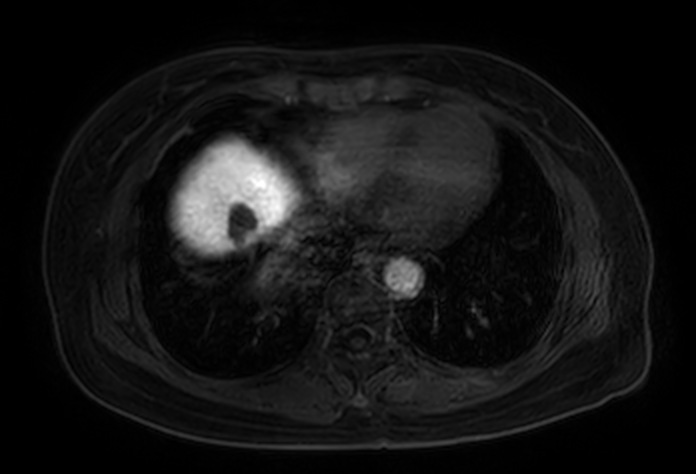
Preoperative liver MRI, hepatobiliary phase (gadoxetate): 6 axial images, cranial to caudal.
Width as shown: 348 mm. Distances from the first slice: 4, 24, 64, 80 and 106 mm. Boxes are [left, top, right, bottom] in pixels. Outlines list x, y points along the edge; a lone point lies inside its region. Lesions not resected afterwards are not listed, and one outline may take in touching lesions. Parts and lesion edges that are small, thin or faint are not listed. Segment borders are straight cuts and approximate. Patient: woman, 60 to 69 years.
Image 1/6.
Shows segments IV and VIII. Lesion at [228, 202, 259, 245], in segment VIII, extending into segment IV, measuring 22 mm on this slice, hypointense relative to the liver.
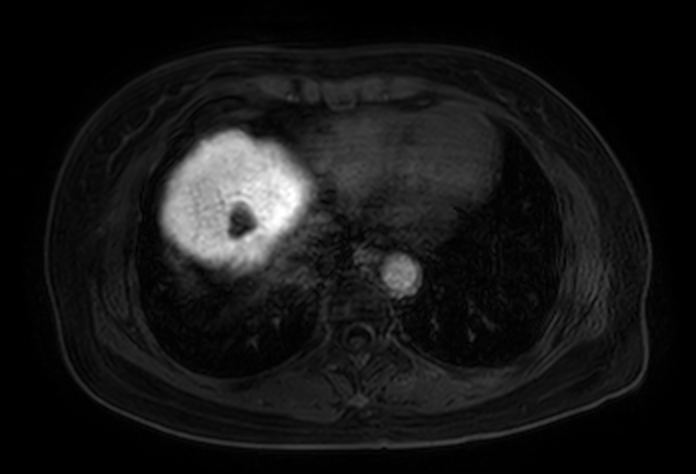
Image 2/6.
Shows segments IV, VII and VIII. Lesion at [228, 202, 257, 239], located in segment VIII, extending into segment IV, 20 mm across on this slice, hypointense relative to the liver.
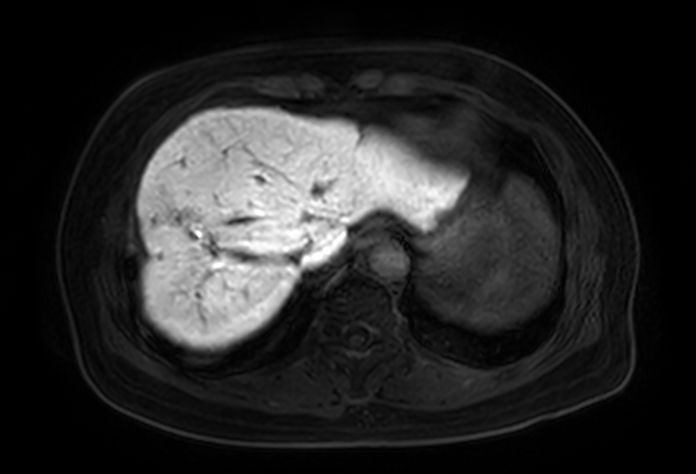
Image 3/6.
Shows segments I, II, IV, VII and VIII.
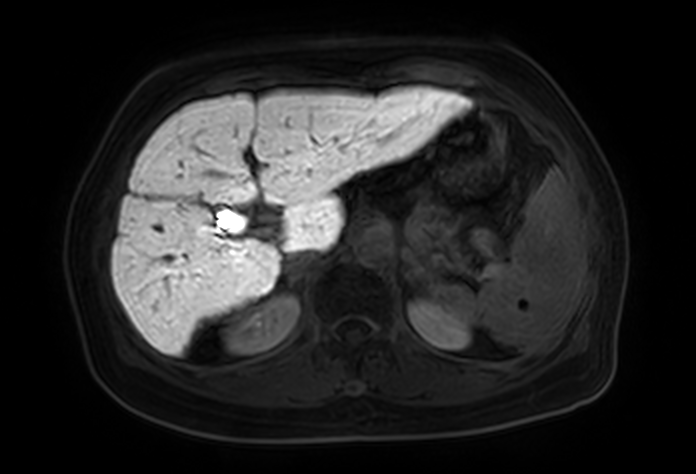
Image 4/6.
Shows segments I, III, IV, V and VI.
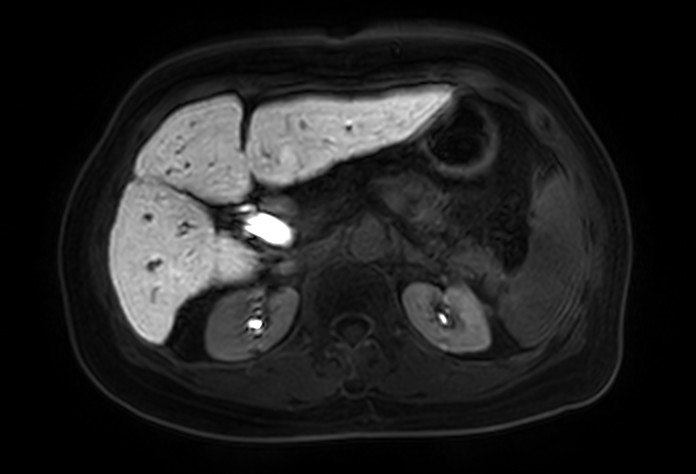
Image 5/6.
Shows segments III, IV, V and VI.
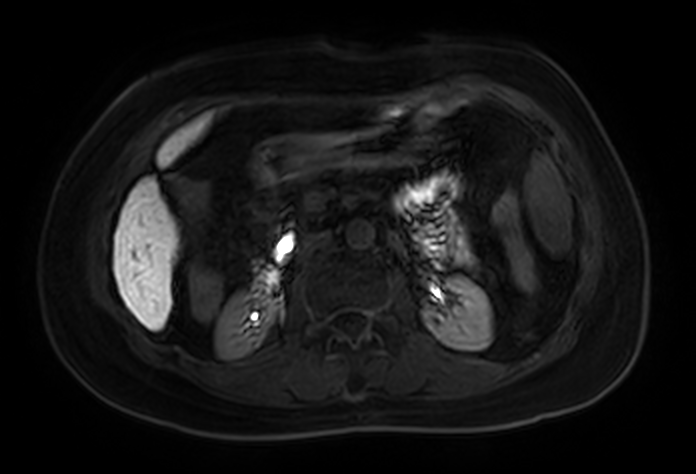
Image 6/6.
Shows the liver.
Impression: lesion in segment VIII with extension into segment IV, up to 22 mm across; later resected. Pathology result on record: hepatocellular carcinoma. Non-tumoral liver on pathology: fibrosis or cirrhosis.